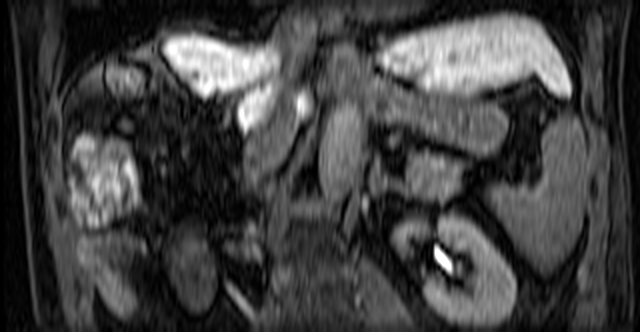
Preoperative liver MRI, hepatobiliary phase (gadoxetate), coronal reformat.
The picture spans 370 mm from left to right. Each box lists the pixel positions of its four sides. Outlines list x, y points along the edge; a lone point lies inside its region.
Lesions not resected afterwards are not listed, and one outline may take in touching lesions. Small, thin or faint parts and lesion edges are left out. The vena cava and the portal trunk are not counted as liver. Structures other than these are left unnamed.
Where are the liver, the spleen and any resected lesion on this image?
The liver is seen at outline (173, 36) (208, 36) (211, 42) (223, 42) (225, 47) (236, 47) (239, 52) (272, 52) (277, 58) (275, 66) (271, 66) (268, 72) (260, 72) (257, 79) (257, 86) (267, 89) (257, 117) (251, 118) (249, 123) (242, 123) (238, 112) (244, 97) (242, 92) (198, 92) (170, 60) (166, 48) and box left=294, top=93, right=311, bottom=118 and box left=384, top=16, right=569, bottom=92. The spleen is seen at outline (561, 114) (572, 114) (579, 125) (583, 185) (567, 247) (552, 264) (543, 264) (512, 232) (496, 193) (501, 187) (505, 192) (540, 190) (546, 180) (544, 141).
No lesion that was later resected is cut by this slice.